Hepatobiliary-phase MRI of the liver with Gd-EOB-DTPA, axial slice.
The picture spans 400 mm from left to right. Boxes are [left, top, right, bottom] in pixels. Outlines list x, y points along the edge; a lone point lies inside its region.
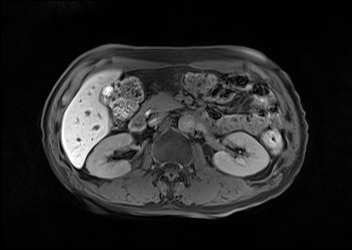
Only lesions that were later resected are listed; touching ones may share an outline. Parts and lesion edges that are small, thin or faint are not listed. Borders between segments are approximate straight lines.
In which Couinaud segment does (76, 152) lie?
Segment VI.
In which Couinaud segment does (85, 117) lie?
Segment V.
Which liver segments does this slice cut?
Segments IV, V and VI.